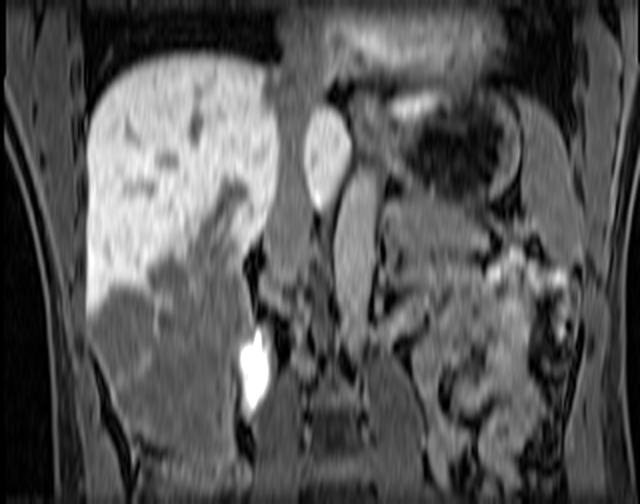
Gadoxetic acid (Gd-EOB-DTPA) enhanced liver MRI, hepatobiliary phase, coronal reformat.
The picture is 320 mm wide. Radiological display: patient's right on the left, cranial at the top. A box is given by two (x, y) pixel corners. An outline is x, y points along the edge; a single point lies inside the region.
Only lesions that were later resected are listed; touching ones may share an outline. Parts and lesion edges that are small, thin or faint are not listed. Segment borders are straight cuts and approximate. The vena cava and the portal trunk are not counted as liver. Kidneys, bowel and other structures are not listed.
The liver is seen at (84, 49)-(279, 461) and (304, 112)-(349, 209) and (394, 91)-(435, 118). The spleen is seen at (518, 98)-(581, 258). The focal liver lesion lies at (84, 210)-(257, 461), located in S5, measuring 128 mm on this slice, darker than the surrounding parenchyma.